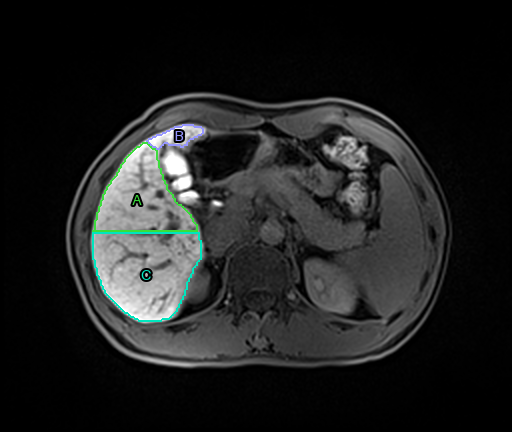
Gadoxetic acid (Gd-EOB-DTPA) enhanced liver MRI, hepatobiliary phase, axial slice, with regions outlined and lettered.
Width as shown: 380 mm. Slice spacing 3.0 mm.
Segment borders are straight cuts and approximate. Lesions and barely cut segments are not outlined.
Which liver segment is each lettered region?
A: S5
B: S4
C: S6